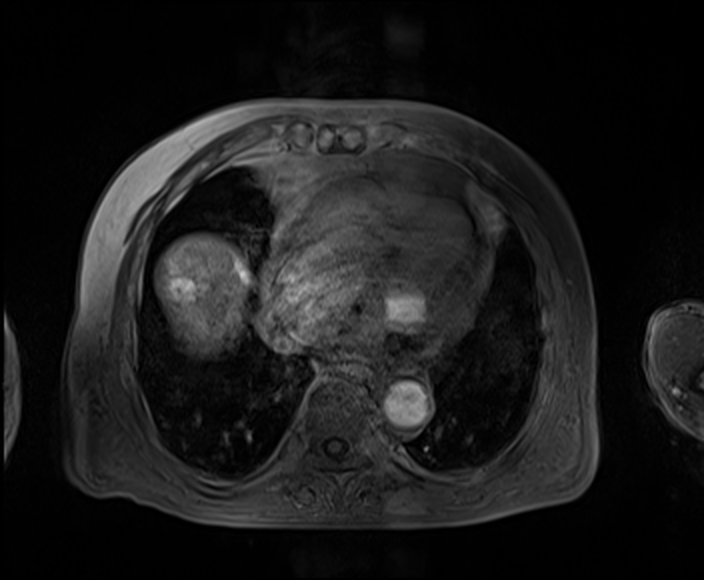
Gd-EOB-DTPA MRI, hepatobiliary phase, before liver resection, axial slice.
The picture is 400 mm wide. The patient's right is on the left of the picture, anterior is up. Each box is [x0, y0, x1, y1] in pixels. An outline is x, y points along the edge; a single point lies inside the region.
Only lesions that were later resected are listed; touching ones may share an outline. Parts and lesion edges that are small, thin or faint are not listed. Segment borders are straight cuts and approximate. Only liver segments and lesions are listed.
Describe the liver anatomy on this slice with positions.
S8 lies at outline 196,232 227,242 249,272 249,289 243,300 241,317 217,341 192,341 182,337 168,315 156,279 158,264 166,250 182,234. The focal liver lesion is seen at outline 182,234 215,236 237,252 247,270 241,313 217,341 192,341 182,337 166,309 162,260, located in S8, 64 mm across on this slice.